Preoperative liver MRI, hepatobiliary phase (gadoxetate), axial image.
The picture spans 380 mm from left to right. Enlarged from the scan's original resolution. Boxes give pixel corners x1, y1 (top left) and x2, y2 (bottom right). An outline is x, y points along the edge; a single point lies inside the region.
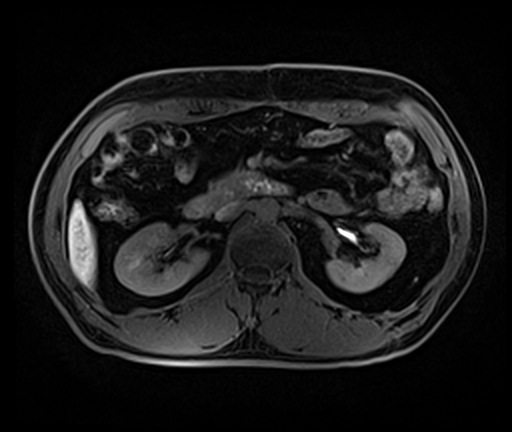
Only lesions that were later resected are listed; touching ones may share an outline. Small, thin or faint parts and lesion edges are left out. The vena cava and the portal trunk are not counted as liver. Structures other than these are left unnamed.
The liver is seen at outline 76,204 83,210 83,217 89,226 93,242 95,267 91,283 84,283 76,275 70,261 70,216. The right back muscle group (paraspinal) lies at outline 212,288 251,294 251,313 245,317 225,302 239,326 231,341 200,345 199,349 166,349 138,341 128,331 132,318 163,316 177,324 180,306. The left back muscle group (paraspinal) lies at outline 288,280 336,322 342,316 350,322 367,318 379,326 379,335 341,353 304,353 303,347 282,349 270,343 262,333 260,306 266,298 279,298.
No lesion that was later resected is cut by this slice.